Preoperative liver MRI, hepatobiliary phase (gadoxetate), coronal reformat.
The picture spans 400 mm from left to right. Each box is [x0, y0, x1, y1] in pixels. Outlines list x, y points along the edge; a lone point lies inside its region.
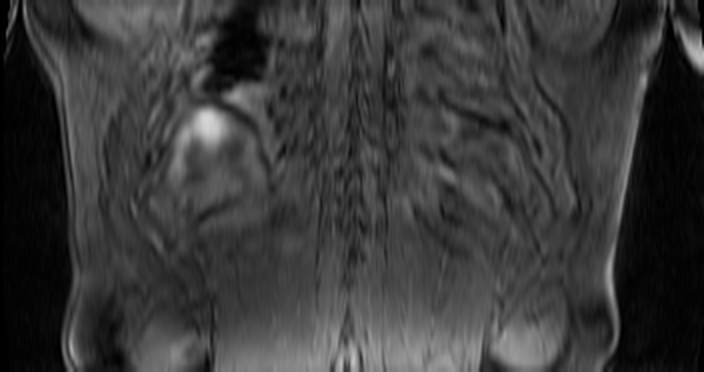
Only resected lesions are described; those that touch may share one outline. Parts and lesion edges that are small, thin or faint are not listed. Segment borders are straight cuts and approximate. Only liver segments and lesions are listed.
{"segment 6": "outline 187,110 216,110 219,116 225,117 225,126 233,129 235,143 195,144 192,138 178,138 181,122 204,122 206,120 204,115 187,115"}